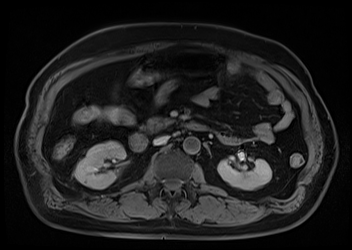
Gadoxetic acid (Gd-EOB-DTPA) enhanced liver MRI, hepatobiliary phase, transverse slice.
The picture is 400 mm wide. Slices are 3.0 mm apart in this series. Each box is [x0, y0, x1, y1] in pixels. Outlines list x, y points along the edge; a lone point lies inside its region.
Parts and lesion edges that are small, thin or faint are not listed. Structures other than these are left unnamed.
Anatomy and findings:
- Right paraspinal muscle group (erector spinae): [89, 193, 166, 219]
- Left paraspinal muscle group (erector spinae): [176, 197, 260, 223]